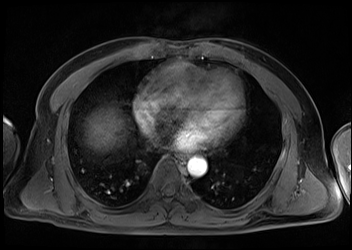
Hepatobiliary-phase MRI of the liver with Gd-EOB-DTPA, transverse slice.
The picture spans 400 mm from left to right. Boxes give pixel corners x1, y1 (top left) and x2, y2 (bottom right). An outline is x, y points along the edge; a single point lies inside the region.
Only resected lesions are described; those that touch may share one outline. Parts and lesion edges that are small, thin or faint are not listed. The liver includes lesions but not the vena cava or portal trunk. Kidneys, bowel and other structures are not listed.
Liver: outline 100,112 112,113 120,123 120,129 118,131 115,142 107,148 95,147 88,141 87,126 89,119 94,114.
No resected lesion lies on this slice.